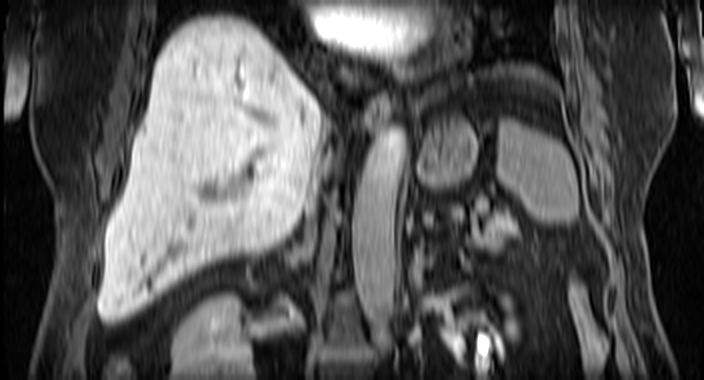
Liver MRI in the hepatobiliary phase after gadoxetic acid, coronal reformat.
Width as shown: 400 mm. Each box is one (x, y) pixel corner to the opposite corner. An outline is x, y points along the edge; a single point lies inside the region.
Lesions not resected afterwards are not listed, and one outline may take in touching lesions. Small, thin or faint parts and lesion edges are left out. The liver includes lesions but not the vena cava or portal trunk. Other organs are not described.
Liver: outline 195,16 240,16 301,80 325,122 309,159 313,172 307,175 286,242 256,258 226,258 201,268 163,289 122,326 103,326 96,302 108,217 124,193 134,138 148,109 166,38 176,37. The spleen occupies outline 501,116 514,116 516,121 522,121 533,132 540,132 561,149 569,164 573,186 575,215 568,221 539,221 536,215 530,215 518,191 502,183 498,172.
No resected lesion lies on this slice.